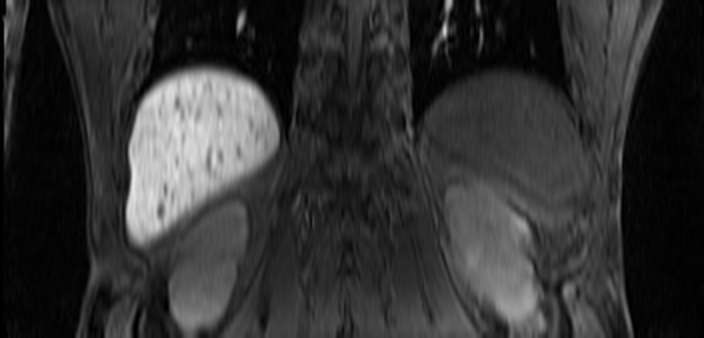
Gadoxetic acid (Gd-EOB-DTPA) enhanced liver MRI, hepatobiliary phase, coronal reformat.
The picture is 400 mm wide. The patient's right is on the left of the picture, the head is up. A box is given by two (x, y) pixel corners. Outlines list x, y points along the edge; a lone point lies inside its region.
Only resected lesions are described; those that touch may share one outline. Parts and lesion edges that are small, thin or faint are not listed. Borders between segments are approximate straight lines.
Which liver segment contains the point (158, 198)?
Segment VI.
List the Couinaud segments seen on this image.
Segments VI and VII.